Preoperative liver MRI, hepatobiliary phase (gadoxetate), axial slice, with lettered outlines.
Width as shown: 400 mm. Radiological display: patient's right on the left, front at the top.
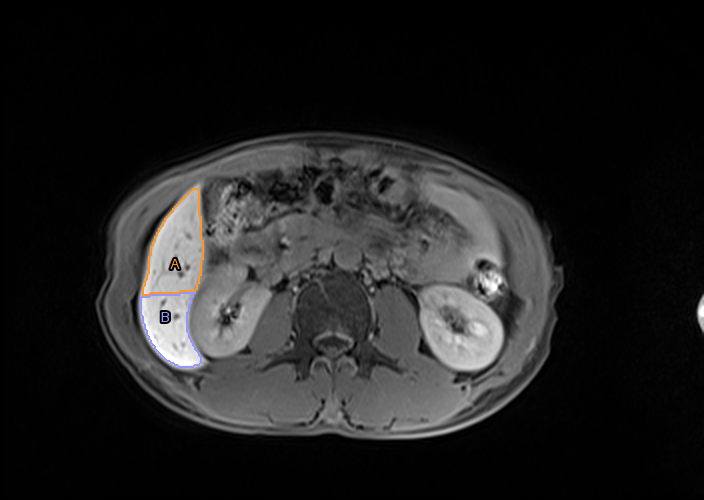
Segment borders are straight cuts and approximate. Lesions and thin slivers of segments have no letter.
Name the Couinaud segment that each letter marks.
A: segment V
B: segment VI